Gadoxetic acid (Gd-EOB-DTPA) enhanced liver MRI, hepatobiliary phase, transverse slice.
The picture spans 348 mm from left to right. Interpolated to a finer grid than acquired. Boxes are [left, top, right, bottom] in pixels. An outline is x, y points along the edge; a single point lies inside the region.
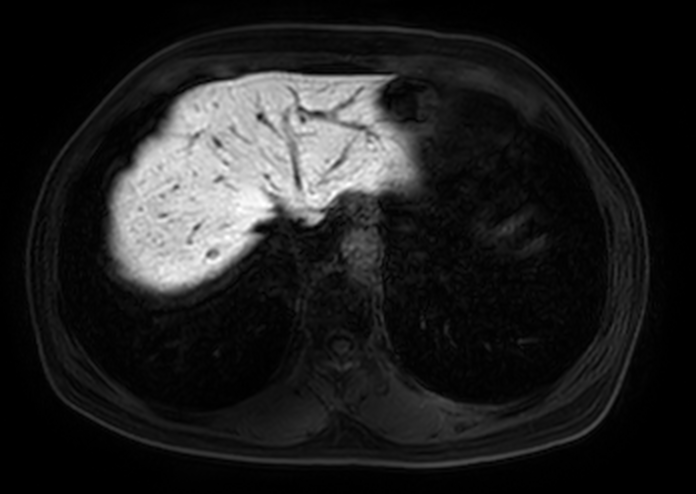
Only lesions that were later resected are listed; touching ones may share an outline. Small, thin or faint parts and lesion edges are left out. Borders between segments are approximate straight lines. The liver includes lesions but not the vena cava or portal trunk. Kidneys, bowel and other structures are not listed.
The liver occupies outline 268,72 312,78 391,74 375,97 419,152 413,187 338,191 325,219 311,225 287,213 262,221 249,230 259,237 197,287 148,291 130,283 112,253 106,217 120,176 188,90.
No resected lesion lies on this slice.